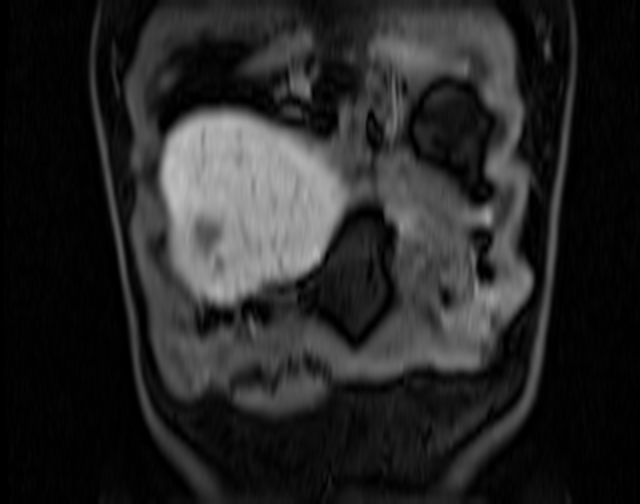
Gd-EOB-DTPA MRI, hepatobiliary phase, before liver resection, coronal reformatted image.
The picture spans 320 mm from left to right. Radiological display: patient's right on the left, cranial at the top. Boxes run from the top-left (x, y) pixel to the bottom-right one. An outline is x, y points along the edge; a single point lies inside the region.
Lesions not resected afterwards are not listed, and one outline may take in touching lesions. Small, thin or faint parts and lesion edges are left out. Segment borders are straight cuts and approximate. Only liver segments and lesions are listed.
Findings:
- S3: outline 327,181 340,182 341,187 347,190 347,201 333,229 329,232 327,243 321,245 322,211 320,204 322,190 326,187
- S4: outline 201,112 246,112 249,119 278,126 305,147 316,147 329,169 319,204 321,250 313,264 290,279 237,286 234,300 220,232 198,215 186,188 188,120
- S5: outline 185,188 193,197 197,215 219,232 228,300 207,300 198,286 190,285 182,267 174,264 178,253 166,189
- S8: outline 186,120 187,145 185,148 185,187 166,188 166,183 162,180 162,169 170,134 176,131 177,126 184,126
- Liver lesion: outline 201,210 225,211 223,236 219,239 221,257 227,260 224,272 214,271 213,252 211,253 211,264 201,265 200,253 194,250 192,243 192,218 198,217 and outline 219,357 250,357 251,362 245,365 244,370 229,370 226,363 218,362; located in S5, partly also S4; longest diameter 33 mm here (largest piece); hypointense relative to the liver